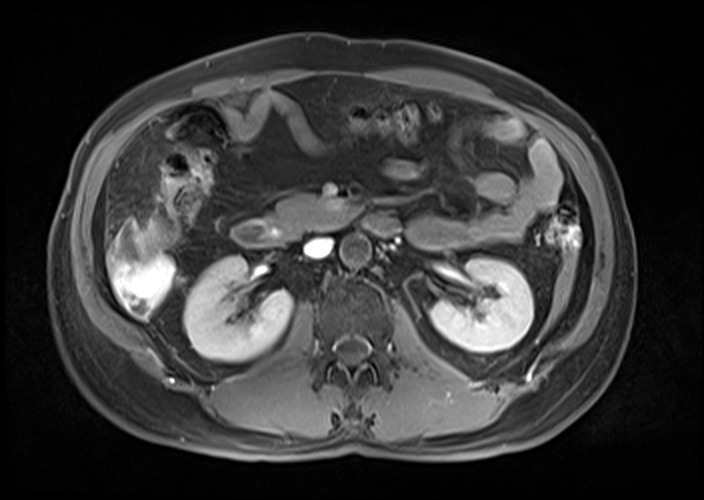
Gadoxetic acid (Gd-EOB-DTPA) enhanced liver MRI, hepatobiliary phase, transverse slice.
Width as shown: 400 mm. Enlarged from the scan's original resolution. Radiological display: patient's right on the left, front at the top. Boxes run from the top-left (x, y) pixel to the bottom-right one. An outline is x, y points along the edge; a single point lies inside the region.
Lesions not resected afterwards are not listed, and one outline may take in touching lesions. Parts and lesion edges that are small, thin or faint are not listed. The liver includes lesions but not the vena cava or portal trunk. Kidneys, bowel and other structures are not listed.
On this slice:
- Liver: outline 130,216 139,222 142,232 150,227 154,216 167,216 173,224 173,239 163,246 165,253 175,260 173,281 147,319 122,307 108,273 108,240 120,231
- Spleen: outline 568,262 573,264 573,279 567,286 567,297 563,302 563,307 559,310 557,319 550,321 548,316 556,299 558,276 564,271 564,266
- Right paraspinal muscle group: outline 272,382 309,386 314,394 320,388 337,386 341,392 341,407 337,413 329,414 327,431 308,437 295,429 281,435 248,429 226,421 210,403 210,392
- Left paraspinal muscle group: outline 392,382 403,382 404,386 417,384 428,392 491,398 495,407 489,417 475,425 438,429 413,437 376,437 370,429 376,418 370,415 364,419 358,398 369,394 372,388 387,392
- Hepatic lesion: outline 130,216 139,222 142,232 150,227 154,216 167,216 173,224 173,239 163,246 165,253 175,260 173,281 147,319 122,307 108,273 108,240 120,231; measuring 60 mm on this slice